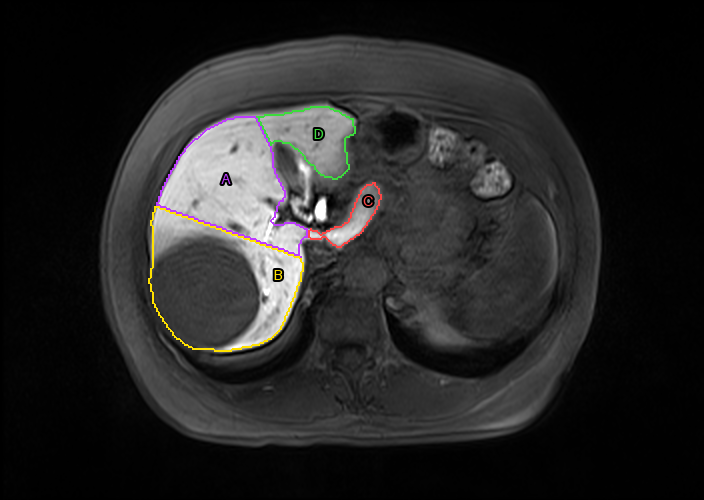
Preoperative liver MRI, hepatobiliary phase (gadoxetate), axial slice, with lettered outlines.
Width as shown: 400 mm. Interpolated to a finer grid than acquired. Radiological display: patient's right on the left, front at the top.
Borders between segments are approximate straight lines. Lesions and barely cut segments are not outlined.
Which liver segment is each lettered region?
A: Couinaud segment V
B: Couinaud segment VI
C: Couinaud segment I
D: Couinaud segment IV